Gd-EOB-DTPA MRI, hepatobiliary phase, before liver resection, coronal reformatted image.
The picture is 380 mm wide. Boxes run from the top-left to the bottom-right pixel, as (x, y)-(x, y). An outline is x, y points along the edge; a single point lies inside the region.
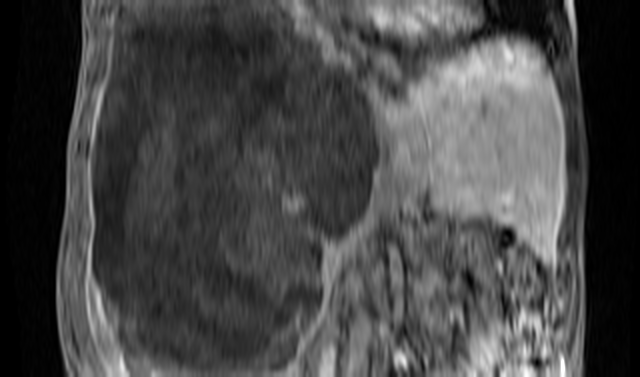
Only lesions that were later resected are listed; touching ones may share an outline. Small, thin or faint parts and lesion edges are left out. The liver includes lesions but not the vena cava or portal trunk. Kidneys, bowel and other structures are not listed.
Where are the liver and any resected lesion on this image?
The liver is seen at outline (114, 0) (307, 0) (339, 41) (353, 42) (337, 51) (387, 112) (406, 110) (419, 71) (534, 41) (553, 66) (563, 113) (557, 269) (500, 217) (449, 217) (426, 188) (418, 217) (383, 211) (385, 234) (345, 254) (337, 293) (327, 296) (331, 328) (313, 331) (299, 376) (104, 376) (108, 360) (84, 298) (92, 216) (84, 172). Hepatic lesion: box (88, 0)-(387, 376), 249 mm across on this slice, hypointense relative to the liver.